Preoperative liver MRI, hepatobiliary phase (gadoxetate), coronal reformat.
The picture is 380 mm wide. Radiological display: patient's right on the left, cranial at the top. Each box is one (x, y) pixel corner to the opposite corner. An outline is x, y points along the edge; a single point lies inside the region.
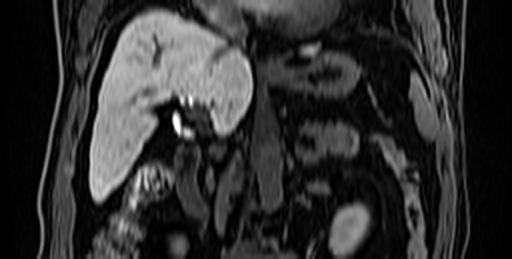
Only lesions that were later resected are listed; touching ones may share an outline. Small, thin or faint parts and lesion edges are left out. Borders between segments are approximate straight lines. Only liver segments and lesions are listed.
{"Couinaud segment I": "outline 235,52 247,57 253,91 235,128 230,133 217,133 212,125 216,124 217,117 226,114 210,110 218,104 214,100 216,90 228,79 220,71 220,65 228,65", "Couinaud segment II": "(298, 45) to (319, 56)", "Couinaud segment IV": "outline 213,32 216,36 222,36 227,41 229,49 235,49 233,55 229,57 229,63 219,65 219,71 224,73 227,78 224,84 218,83 216,75 218,69 214,67 220,49 212,35", "Couinaud segment V": "(88, 113) to (157, 205)", "Couinaud segment VIII": "(98, 8) to (219, 113)"}